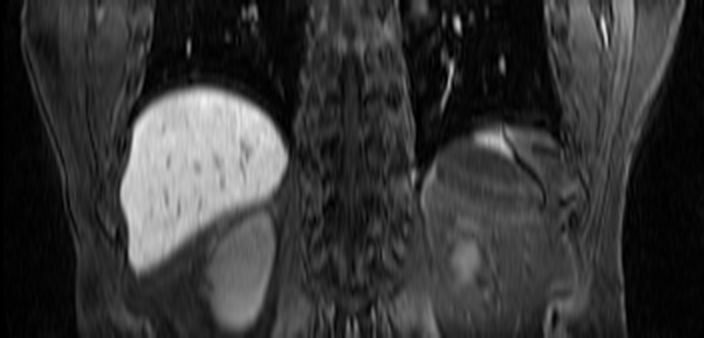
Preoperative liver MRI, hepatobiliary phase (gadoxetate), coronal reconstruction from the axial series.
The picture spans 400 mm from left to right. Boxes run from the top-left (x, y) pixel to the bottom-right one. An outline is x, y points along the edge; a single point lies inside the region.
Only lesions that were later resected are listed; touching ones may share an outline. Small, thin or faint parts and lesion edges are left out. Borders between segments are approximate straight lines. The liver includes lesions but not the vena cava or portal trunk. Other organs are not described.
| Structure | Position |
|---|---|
| liver | (122, 90) to (285, 274) and (474, 132) to (509, 147) |
| spleen | (438, 148) to (537, 210) |
No resected lesion lies on this slice.